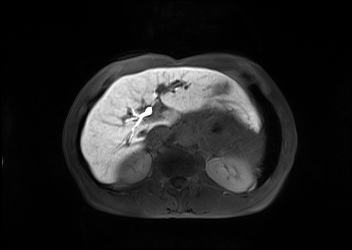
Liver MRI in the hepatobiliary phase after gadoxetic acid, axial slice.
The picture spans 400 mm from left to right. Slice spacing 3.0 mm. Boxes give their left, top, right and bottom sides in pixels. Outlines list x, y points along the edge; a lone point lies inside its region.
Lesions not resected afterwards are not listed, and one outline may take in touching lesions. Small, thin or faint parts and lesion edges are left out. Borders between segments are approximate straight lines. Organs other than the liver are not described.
Segment I lies at (169, 118). Segment III is seen at (187, 88). Segment IV lies at (146, 82). Segment VII lies at (104, 147). Segment VIII: (122, 106). The liver lesion lies at left=211, top=81, right=230, bottom=95, in segment III, 25 mm across on this slice, hypointense relative to the liver.